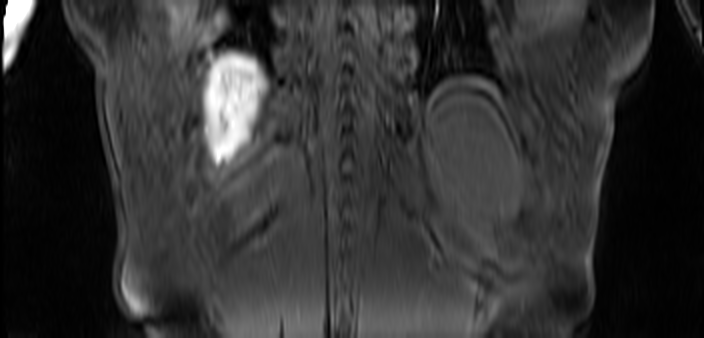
Liver MRI in the hepatobiliary phase after gadoxetic acid, coronal reconstruction from the axial series.
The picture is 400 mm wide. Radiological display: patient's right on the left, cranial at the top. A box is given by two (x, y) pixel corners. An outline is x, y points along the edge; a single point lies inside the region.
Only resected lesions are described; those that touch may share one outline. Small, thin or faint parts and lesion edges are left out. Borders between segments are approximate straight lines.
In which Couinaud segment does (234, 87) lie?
Segment VII.
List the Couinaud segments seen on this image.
Segments VI and VII.